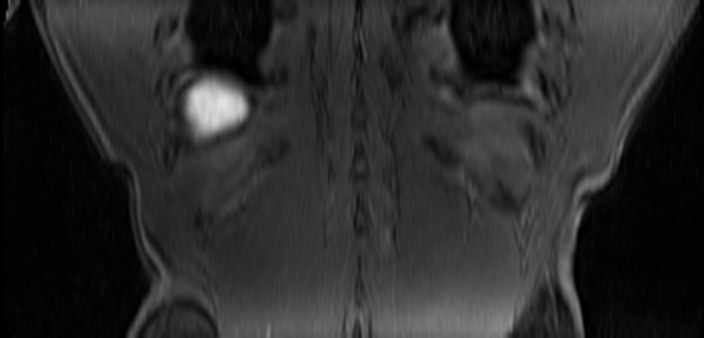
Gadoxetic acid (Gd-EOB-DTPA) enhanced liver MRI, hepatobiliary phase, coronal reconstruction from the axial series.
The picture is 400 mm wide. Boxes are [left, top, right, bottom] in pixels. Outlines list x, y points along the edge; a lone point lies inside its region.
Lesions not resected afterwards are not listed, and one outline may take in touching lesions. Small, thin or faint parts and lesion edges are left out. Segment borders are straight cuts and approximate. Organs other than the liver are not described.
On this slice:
- S7: [188, 85, 245, 131]
No resected lesion lies on this slice.